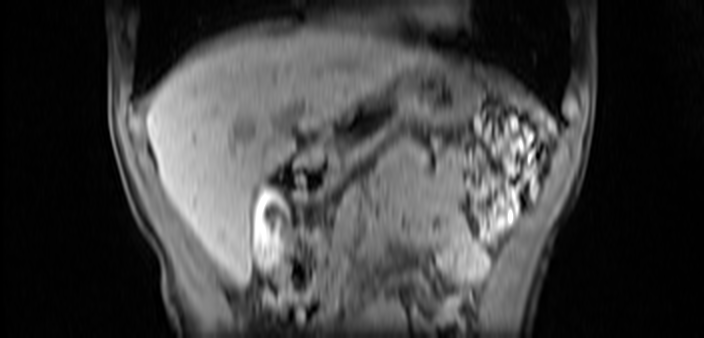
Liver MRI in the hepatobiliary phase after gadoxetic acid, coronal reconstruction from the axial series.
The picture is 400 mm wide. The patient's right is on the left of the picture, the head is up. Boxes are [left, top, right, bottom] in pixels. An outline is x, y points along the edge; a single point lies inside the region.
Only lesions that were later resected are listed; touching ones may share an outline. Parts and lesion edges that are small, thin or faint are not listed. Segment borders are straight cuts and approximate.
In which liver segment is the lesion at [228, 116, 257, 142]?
Segment IV.
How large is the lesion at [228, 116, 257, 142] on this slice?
About 20 mm.
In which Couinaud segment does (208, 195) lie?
Segment V.
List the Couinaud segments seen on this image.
Segments II, III, IV, V and VIII.
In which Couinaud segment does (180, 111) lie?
Segment VIII.
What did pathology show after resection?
Hepatocellular carcinoma.